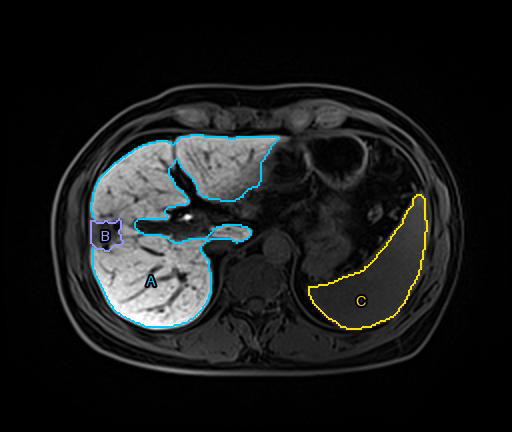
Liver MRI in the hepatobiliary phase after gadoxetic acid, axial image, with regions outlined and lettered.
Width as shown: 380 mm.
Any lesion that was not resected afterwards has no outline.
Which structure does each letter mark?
A: liver
B: lesion (later resected)
C: spleen